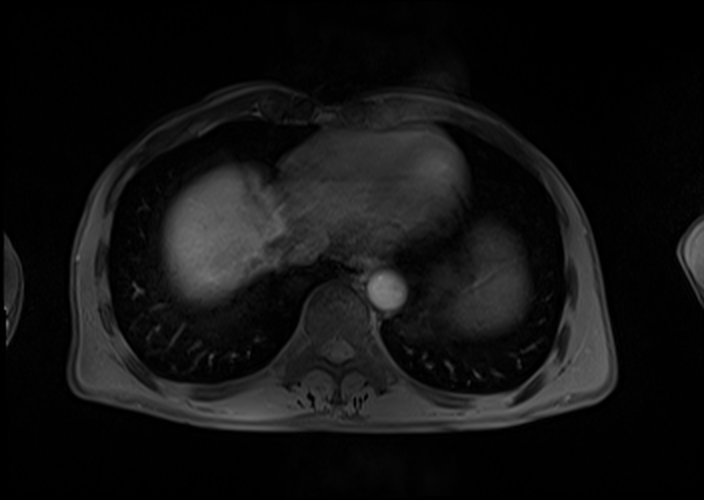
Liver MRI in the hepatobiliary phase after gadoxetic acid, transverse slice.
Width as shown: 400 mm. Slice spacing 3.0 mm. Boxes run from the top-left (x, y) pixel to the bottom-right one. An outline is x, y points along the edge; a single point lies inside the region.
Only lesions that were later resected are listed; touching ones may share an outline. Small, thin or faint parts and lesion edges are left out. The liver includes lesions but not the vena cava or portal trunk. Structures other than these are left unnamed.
Located structures:
- Liver: (168, 170) to (279, 293)